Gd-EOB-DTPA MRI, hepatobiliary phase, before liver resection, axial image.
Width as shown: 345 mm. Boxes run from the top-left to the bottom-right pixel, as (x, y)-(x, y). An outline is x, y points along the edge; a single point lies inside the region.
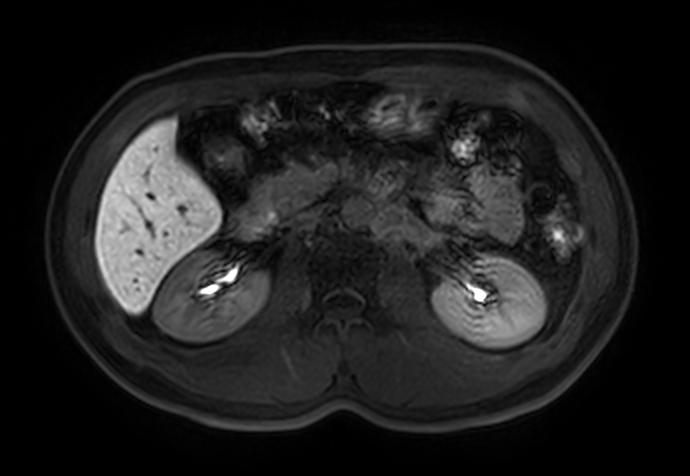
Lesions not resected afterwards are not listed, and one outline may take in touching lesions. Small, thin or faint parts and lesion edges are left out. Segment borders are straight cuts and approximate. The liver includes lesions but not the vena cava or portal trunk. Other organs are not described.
The liver occupies outline (164, 120) (175, 122) (175, 155) (215, 198) (219, 221) (203, 241) (171, 264) (143, 309) (128, 311) (114, 297) (100, 269) (96, 253) (98, 216) (106, 184) (122, 154) (142, 132). The right paraspinal musculature occupies outline (286, 334) (296, 344) (314, 338) (333, 344) (331, 377) (325, 387) (311, 395) (248, 399) (200, 383) (180, 365) (184, 356) (206, 348). The left paraspinal musculature occupies outline (386, 336) (427, 336) (446, 346) (497, 360) (507, 371) (499, 383) (467, 399) (449, 403) (386, 401) (370, 395) (348, 367) (352, 338).